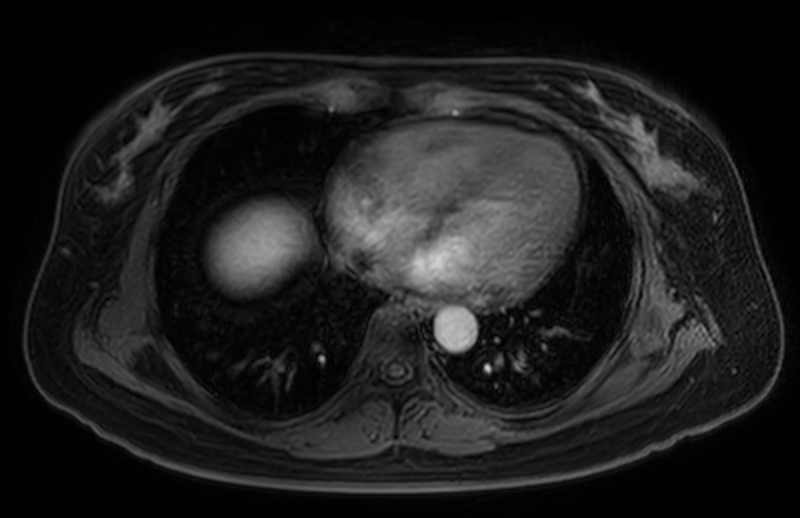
Liver MRI in the hepatobiliary phase after gadoxetic acid, axial slice.
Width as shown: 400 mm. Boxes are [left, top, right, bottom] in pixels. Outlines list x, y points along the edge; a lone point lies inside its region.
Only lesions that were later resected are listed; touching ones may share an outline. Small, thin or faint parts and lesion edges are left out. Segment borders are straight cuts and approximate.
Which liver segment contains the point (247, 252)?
Segment VIII.
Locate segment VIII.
Outline 240,214 249,214 293,236 297,242 295,257 281,273 245,289 228,285 216,273 212,261 218,230.
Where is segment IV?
Outline 258,206 281,206 289,210 295,220 297,235 294,237 248,213 252,208.
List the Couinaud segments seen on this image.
Segments IV and VIII.